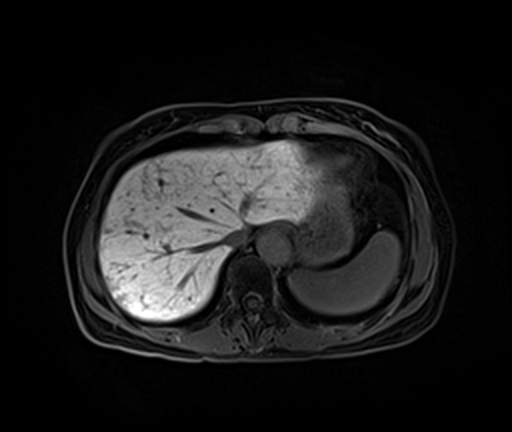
Liver MRI in the hepatobiliary phase after gadoxetic acid, transverse slice.
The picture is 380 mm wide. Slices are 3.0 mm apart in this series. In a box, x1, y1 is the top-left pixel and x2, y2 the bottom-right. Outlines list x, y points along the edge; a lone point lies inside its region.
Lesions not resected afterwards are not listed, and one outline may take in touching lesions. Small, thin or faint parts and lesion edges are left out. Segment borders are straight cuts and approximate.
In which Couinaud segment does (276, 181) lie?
Segment 2.
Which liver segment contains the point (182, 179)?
Segment 4.
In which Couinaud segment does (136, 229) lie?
Segment 8.
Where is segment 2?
Outline 280,140 297,144 310,162 317,162 323,168 323,183 337,186 341,190 341,195 318,199 299,221 272,219 265,223 242,223 234,229 202,150 253,148.
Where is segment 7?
Outline 214,244 223,244 229,251 217,270 215,283 207,301 185,315 173,319 138,317 124,309 108,287 104,275 108,270 125,268.
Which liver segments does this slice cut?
Segments 2, 4, 7 and 8.